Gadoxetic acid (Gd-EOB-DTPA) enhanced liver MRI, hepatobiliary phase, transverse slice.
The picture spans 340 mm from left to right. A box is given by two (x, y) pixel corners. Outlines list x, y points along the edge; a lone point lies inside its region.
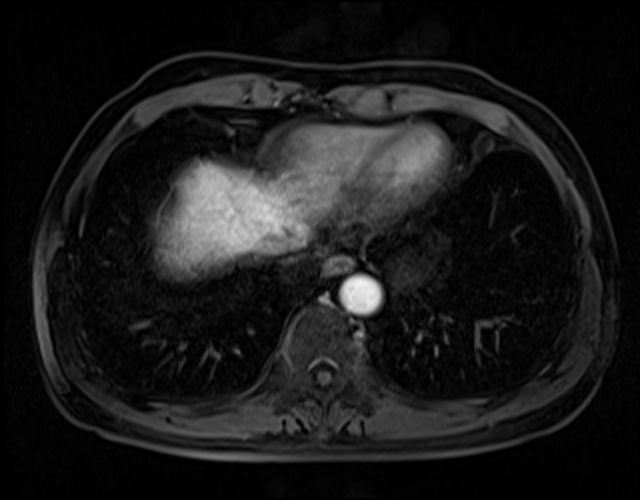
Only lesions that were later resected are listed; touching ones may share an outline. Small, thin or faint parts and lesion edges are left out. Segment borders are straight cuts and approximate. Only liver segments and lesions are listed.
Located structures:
- Segment II: outline (282, 194) (289, 194) (293, 203) (301, 210) (301, 219) (297, 225) (284, 225) (282, 223) (282, 204) (280, 203)
- Segment IV: outline (204, 164) (243, 174) (260, 186) (273, 188) (281, 204) (281, 227) (254, 241) (186, 199) (182, 195) (184, 178)
- Segment VIII: outline (182, 196) (253, 240) (255, 245) (247, 251) (187, 269) (168, 263) (162, 249) (162, 230)